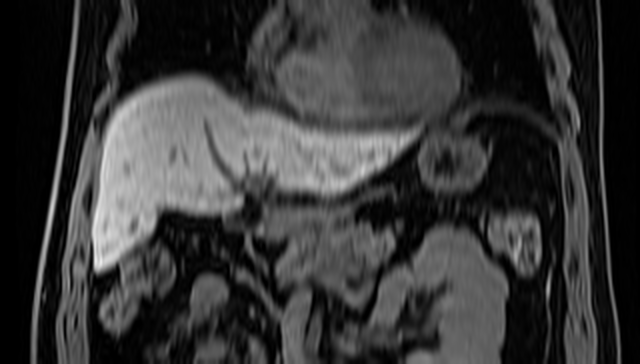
Hepatobiliary-phase MRI of the liver with Gd-EOB-DTPA, coronal reformat.
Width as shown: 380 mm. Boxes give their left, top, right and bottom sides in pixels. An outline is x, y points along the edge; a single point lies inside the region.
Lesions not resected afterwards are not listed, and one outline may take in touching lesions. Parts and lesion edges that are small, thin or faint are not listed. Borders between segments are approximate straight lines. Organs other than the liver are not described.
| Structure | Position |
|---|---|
| segment II (left lateral section, superior) | left=268, top=126, right=419, bottom=181 |
| segment III (left lateral section, inferior) | left=274, top=182, right=357, bottom=196 |
| segment IV (left medial section) | outline (171, 76) (204, 76) (245, 111) (272, 111) (291, 122) (267, 176) (243, 176) (233, 183) (241, 193) (236, 211) (179, 211) (164, 206) (156, 195) (134, 112) (126, 102) (145, 86) |
| segment V (right anterior section, inferior) | left=92, top=207, right=159, bottom=267 |
| segment VIII (right anterior section, superior) | outline (121, 106) (133, 112) (139, 150) (155, 195) (163, 206) (98, 206) (104, 142) (110, 122) |
No resected lesion lies on this slice.